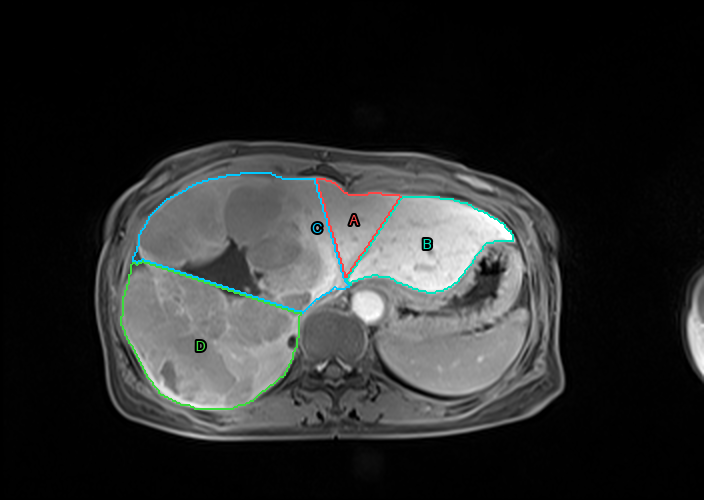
Liver MRI in the hepatobiliary phase after gadoxetic acid, axial slice, with regions outlined and lettered.
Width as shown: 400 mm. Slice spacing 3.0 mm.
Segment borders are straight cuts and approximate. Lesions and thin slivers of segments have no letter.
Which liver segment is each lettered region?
A: segment 4
B: segment 2
C: segment 8
D: segment 7